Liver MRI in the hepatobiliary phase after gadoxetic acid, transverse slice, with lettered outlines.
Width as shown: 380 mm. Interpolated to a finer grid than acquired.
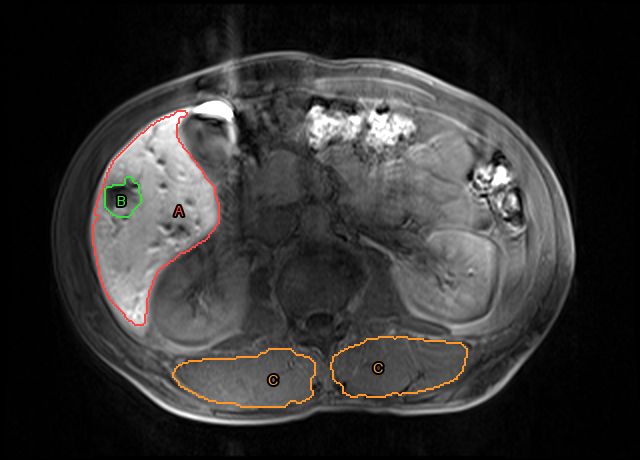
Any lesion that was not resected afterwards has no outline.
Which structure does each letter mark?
A: liver
B: focal liver lesion (later resected)
C: paraspinal muscle group (erector spinae)